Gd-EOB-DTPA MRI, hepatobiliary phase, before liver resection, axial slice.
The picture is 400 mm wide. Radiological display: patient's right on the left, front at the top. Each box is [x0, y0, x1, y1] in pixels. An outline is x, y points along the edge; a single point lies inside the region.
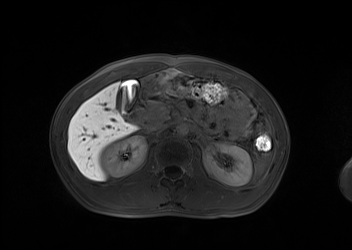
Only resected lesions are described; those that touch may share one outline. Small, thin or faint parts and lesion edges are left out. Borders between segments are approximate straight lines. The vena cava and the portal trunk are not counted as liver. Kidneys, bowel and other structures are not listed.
The liver is seen at outline 117,82 120,83 116,91 114,107 118,115 127,124 134,125 139,129 121,136 119,139 110,143 102,150 99,157 99,164 102,172 106,176 106,180 93,181 79,171 76,164 68,153 69,125 74,114 82,104 105,87. The right paraspinal muscle group lies at (145, 194). The left paraspinal muscle group lies at (197, 196).
This slice passes through no resected lesion.